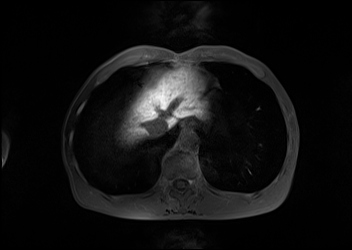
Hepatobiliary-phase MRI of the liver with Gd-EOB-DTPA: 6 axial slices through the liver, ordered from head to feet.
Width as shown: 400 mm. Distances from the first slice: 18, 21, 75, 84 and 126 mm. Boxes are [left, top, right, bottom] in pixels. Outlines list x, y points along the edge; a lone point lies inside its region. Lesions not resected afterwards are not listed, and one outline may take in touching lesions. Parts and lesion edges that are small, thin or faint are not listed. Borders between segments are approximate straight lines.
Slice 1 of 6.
Cuts S1, S2, S4, S7 and S8.
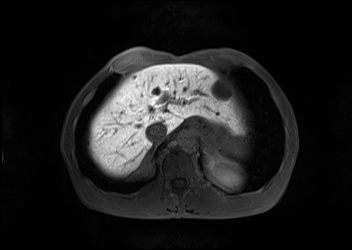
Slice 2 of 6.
Cuts S1, S2, S4, S7 and S8. Liver lesion at [210, 79, 232, 100], lying in S2, longest diameter 27 mm here, darker than the surrounding parenchyma.
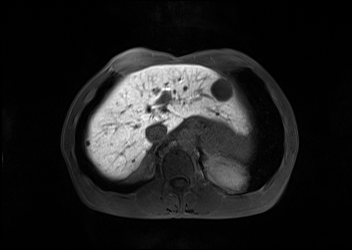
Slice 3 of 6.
Cuts S1, S2, S4, S7 and S8. Liver lesion at [210, 78, 232, 102], located in S2, measuring 29 mm on this slice, hypointense to the surrounding liver.
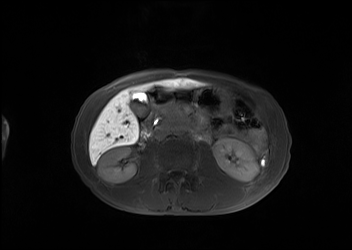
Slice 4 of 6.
Cuts S3, S4, S5 and S6.
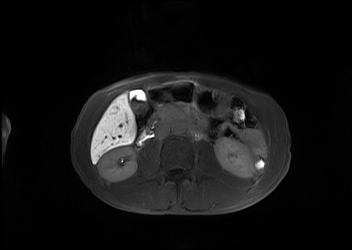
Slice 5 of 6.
Cuts the liver.
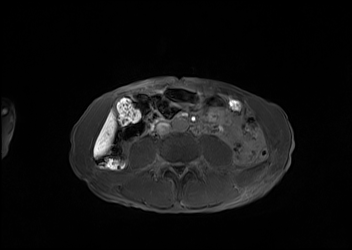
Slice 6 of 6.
Cuts the liver.
Summary: liver lesion in S2 with extension into S3, up to 29 mm across; later resected. Histology of the resected specimen: hepatocellular carcinoma. Pathology of the surrounding liver: fibrosis or cirrhosis.